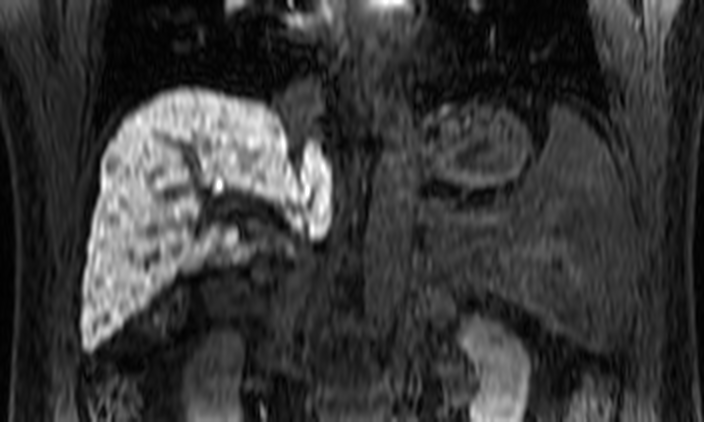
Liver MRI in the hepatobiliary phase after gadoxetic acid, coronal reformatted image.
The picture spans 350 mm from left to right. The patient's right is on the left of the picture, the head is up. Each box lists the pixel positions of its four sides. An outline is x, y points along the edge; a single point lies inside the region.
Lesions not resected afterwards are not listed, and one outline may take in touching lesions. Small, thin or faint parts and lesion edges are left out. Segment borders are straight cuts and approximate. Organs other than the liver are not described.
Segment I is seen at outline (306, 141) (317, 141) (321, 145) (331, 169) (333, 207) (329, 227) (322, 236) (311, 236) (304, 224) (284, 223) (291, 217) (298, 217) (300, 210) (285, 200) (276, 188) (282, 169) (286, 165) (291, 169) (296, 167). Segment V occupies outline (102, 185) (193, 185) (197, 217) (245, 222) (229, 224) (215, 241) (283, 242) (216, 249) (287, 252) (193, 256) (199, 272) (179, 272) (151, 288) (147, 308) (133, 312) (89, 353) (82, 348) (80, 310). Segment VII: outline (279, 128) (285, 141) (285, 163) (275, 184) (272, 184) (272, 173) (266, 167) (266, 161) (270, 157) (265, 156) (264, 153) (268, 151) (270, 141) (274, 139) (274, 129). Segment VIII is seen at outline (175, 88) (206, 88) (218, 96) (262, 104) (279, 125) (273, 129) (273, 139) (263, 153) (269, 157) (265, 167) (271, 173) (271, 184) (229, 184) (226, 180) (213, 180) (210, 184) (102, 184) (102, 157) (120, 125) (145, 104).
This slice passes through no resected lesion.